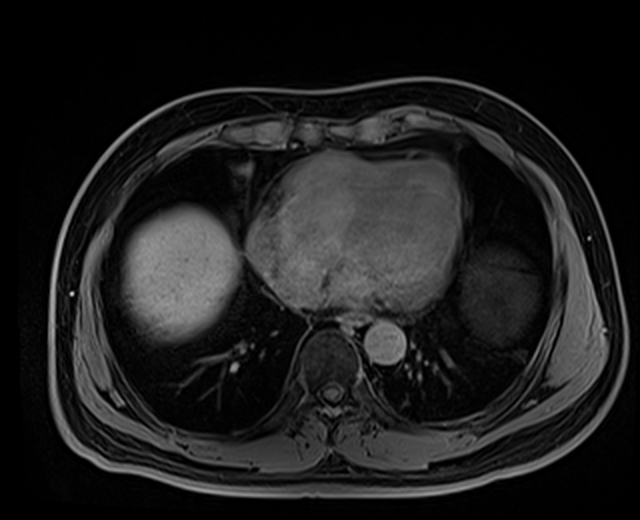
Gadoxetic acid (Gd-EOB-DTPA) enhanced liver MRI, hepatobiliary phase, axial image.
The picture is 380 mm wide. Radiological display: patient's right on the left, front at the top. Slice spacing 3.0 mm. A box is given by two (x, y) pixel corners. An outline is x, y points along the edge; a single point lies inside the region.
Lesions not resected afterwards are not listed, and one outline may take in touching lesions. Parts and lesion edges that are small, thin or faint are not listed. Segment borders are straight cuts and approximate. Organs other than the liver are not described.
Segment 4 is seen at (192, 227). Segment 8: (174, 286).
This slice passes through no resected lesion.